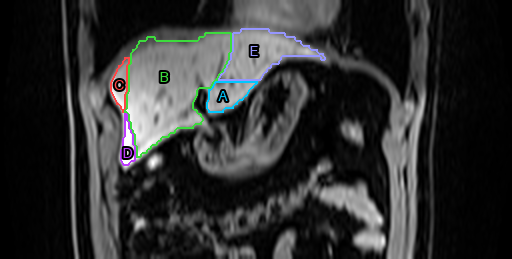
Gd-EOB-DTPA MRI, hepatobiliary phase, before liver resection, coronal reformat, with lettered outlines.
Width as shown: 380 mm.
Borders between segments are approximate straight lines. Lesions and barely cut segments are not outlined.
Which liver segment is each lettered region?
A: segment III (left lateral section, inferior)
B: segment IV (left medial section)
C: segment VIII (right anterior section, superior)
D: segment V (right anterior section, inferior)
E: segment II (left lateral section, superior)